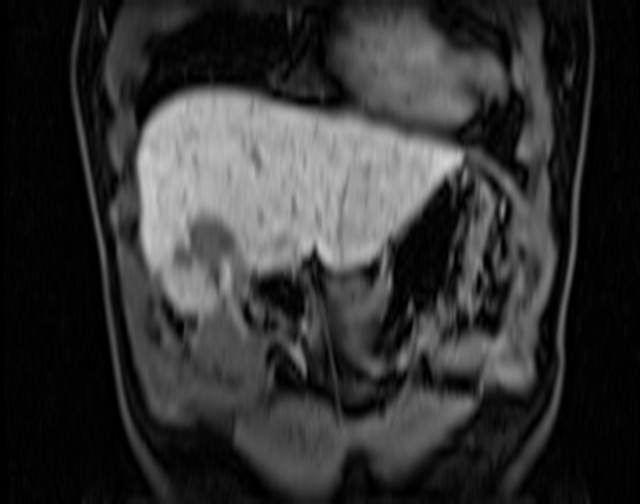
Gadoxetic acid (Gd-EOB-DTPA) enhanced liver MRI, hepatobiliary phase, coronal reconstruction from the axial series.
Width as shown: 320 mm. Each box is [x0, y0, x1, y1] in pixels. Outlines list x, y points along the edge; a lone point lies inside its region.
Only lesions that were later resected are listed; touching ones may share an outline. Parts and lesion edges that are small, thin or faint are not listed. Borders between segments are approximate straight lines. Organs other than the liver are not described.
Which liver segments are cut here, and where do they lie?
Couinaud segment II: (366, 153). Couinaud segment III is seen at (353, 218). Couinaud segment IV lies at (263, 166). Couinaud segment V lies at (190, 249). Couinaud segment VIII lies at (171, 152). The hepatic lesion is seen at box [150, 266, 163, 279] and box [170, 210, 245, 279] and outline 179,287 253,295 233,313 253,336 265,337 263,369 272,384 243,391 242,377 202,376 210,365 192,348 192,330 204,320 202,309 214,302 202,293 179,293, lying in Couinaud segment V, measuring 67 mm on this slice (largest piece), darker than the surrounding parenchyma.